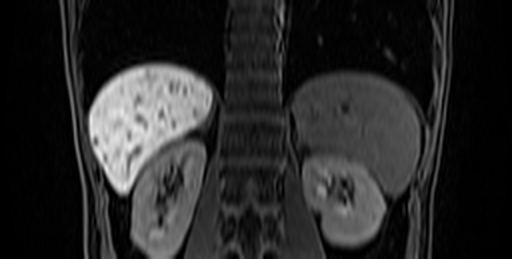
Hepatobiliary-phase MRI of the liver with Gd-EOB-DTPA, coronal reformatted image.
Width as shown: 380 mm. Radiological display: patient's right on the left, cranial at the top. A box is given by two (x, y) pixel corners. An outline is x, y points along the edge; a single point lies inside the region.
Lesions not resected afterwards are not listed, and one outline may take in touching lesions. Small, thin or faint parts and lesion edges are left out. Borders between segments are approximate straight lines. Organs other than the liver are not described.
On this slice:
- Couinaud segment VI: outline (90, 113) (208, 113) (209, 116) (205, 116) (201, 124) (195, 124) (184, 137) (178, 137) (168, 145) (156, 145) (146, 153) (133, 179) (131, 193) (122, 197) (112, 189) (114, 183) (108, 171) (102, 168) (100, 159) (90, 148)
- Couinaud segment VII: outline (134, 65) (177, 65) (185, 73) (196, 73) (203, 78) (211, 94) (211, 104) (207, 112) (90, 112) (98, 104) (100, 90) (117, 73) (122, 73) (124, 69) (132, 69)
No resected lesion lies on this slice.